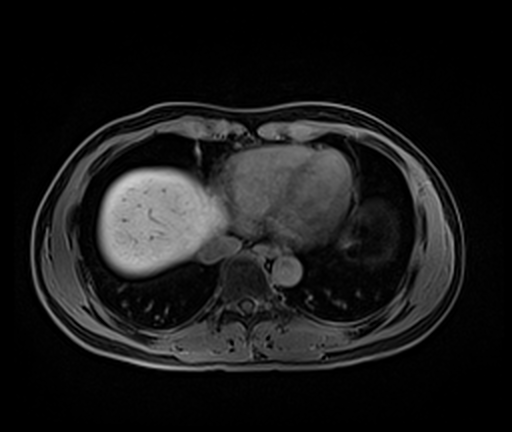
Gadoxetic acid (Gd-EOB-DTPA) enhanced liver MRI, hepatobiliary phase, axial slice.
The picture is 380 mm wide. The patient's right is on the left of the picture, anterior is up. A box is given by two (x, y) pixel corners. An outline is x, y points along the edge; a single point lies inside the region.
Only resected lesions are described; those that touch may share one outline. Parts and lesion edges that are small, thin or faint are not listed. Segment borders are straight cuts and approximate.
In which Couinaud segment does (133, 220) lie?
S8.
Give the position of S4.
Outline (138, 170) (171, 170) (185, 176) (215, 202) (221, 212) (221, 225) (204, 237) (159, 197) (128, 175).
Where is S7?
Outline (106, 252) (181, 252) (187, 255) (151, 271) (124, 271) (108, 259).
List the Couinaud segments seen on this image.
S4, S7 and S8.